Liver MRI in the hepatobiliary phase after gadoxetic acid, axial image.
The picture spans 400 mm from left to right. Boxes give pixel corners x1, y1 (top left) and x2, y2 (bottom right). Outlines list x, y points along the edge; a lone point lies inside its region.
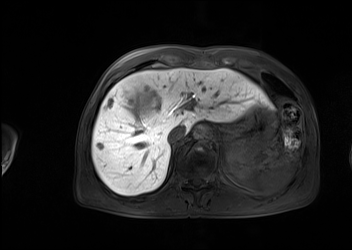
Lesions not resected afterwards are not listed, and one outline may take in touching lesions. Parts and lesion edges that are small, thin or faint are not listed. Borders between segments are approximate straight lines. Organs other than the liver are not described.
Couinaud segment I lies at outline 184,110 193,111 198,117 198,120 191,126 190,129 185,135 186,128 185,126 182,124 175,125 173,121 175,116 177,114 182,112. Couinaud segment II lies at outline 222,68 242,75 257,86 267,96 274,109 272,109 266,104 255,104 242,114 229,121 214,121 205,118 199,119 194,111. Couinaud segment IV is seen at outline 179,68 192,70 221,68 195,109 193,110 197,102 194,94 191,92 179,107 181,111 177,113 174,117 171,116 127,77 134,73 142,71 171,70. Couinaud segment VII occupies outline 166,137 167,137 166,139 170,147 167,169 162,182 154,189 132,195 121,194 108,186 99,175 93,160. Couinaud segment VIII: outline 126,77 173,118 172,121 174,126 165,137 93,159 93,133 100,109 109,92 116,84. The liver lesion is seen at outline 154,89 159,92 160,95 160,109 156,113 155,112 149,120 144,121 139,116 139,100 143,93 152,91, in Couinaud segment VIII, extending into Couinaud segment IV, measuring 39 mm on this slice.